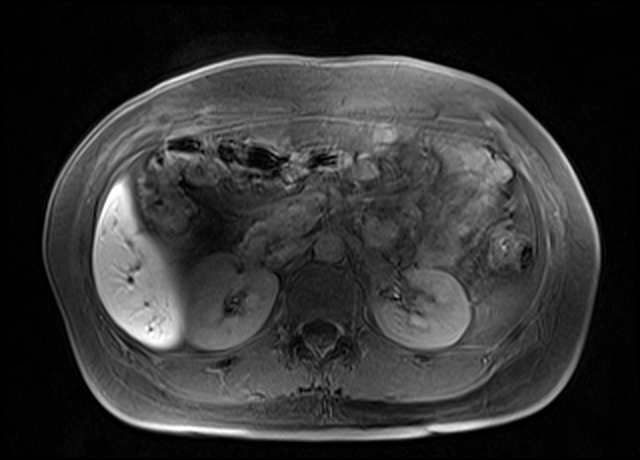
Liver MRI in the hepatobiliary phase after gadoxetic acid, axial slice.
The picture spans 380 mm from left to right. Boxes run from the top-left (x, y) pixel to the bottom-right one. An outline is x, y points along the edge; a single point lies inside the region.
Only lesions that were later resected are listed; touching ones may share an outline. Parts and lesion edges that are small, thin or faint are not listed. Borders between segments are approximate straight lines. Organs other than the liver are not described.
Segment V (right anterior section, inferior): (118, 243). Segment VI (right posterior section, inferior) lies at (142, 299).
No resected lesion lies on this slice.